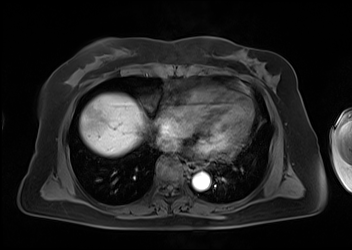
Liver MRI in the hepatobiliary phase after gadoxetic acid: 7 axial slices through the liver, ordered from head to feet.
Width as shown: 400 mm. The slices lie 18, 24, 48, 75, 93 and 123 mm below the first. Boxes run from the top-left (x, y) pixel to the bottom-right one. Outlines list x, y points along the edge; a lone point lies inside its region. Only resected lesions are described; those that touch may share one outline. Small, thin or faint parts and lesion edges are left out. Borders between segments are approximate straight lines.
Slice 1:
Cuts Couinaud segments IV and VIII. Lesion at (85, 106) to (106, 133), located in Couinaud segment VIII, 33 mm across on this slice, hypointense relative to the liver.
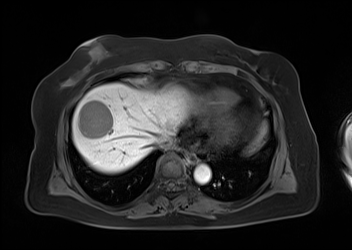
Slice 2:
Cuts Couinaud segments II, IV, VII and VIII. Lesion at (78, 100) to (112, 138), lying in Couinaud segment VIII, longest diameter 46 mm here, darker than the surrounding parenchyma.
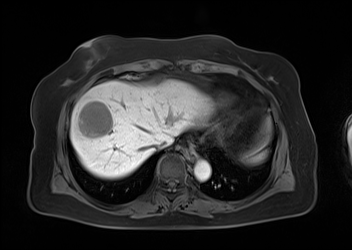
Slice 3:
Cuts Couinaud segments I, II, IV, VII and VIII. Lesion at (79, 101) to (112, 137), in Couinaud segment VIII, 44 mm across on this slice, hypointense to the surrounding liver.
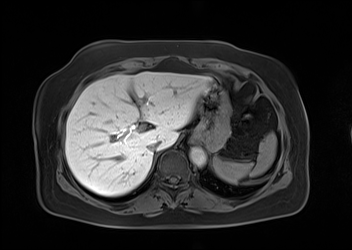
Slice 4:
Cuts Couinaud segments I, III, IV, VII and VIII.
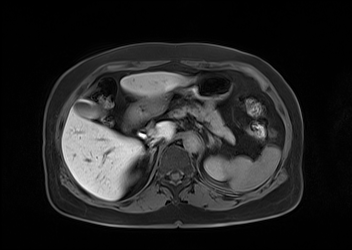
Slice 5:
Cuts Couinaud segments I, III, V and VI.
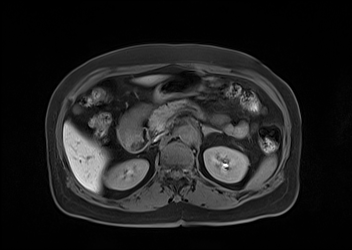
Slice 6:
Cuts the liver.
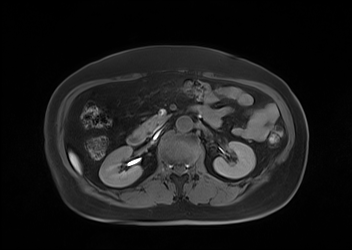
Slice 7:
Cuts the liver.
Impression: lesion in Couinaud segment VIII, up to 46 mm across; later resected. Pathology after resection: hepatocellular carcinoma.